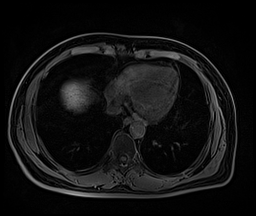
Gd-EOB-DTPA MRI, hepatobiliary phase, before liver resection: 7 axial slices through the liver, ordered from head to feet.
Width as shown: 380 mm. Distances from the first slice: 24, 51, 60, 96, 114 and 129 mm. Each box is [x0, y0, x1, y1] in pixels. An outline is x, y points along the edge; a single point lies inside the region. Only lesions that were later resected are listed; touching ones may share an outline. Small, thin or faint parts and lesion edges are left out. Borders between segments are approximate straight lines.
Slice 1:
Cuts segments IV and VIII.
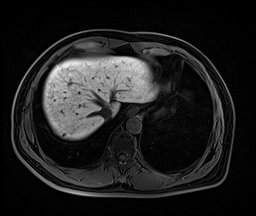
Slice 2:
Cuts segments I, II, IV, VII and VIII.
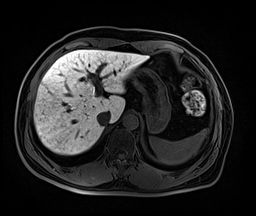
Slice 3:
Cuts segments I, III, IV, VII and VIII.
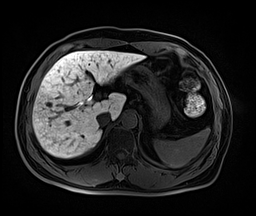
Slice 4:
Cuts segments I, III, IV, VII and VIII.
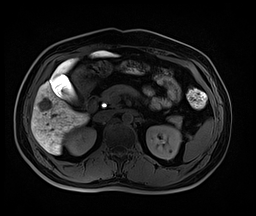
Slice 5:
Cuts segments III, IV, V and VI. Lesion at [37, 97, 51, 111], in segment V, measuring 24 mm on this slice, hypointense relative to the liver.
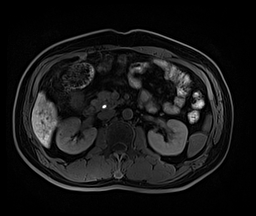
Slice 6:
Cuts the liver.
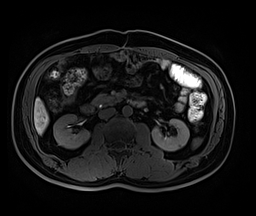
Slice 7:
Cuts the liver.
Overall: lesion in segment V, up to 24 mm across; later resected.